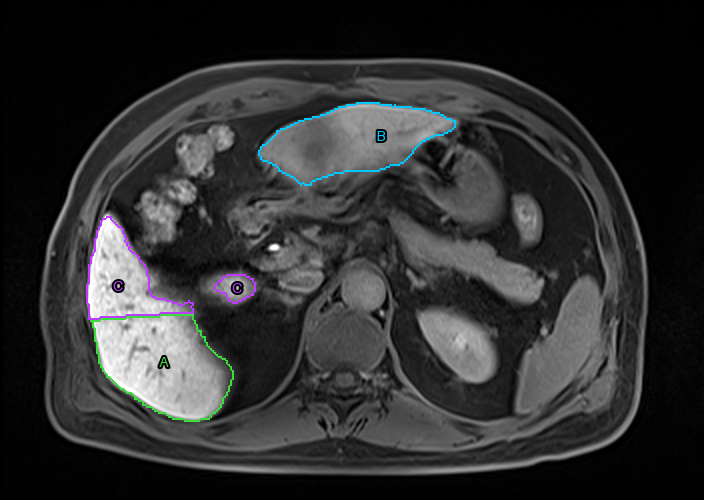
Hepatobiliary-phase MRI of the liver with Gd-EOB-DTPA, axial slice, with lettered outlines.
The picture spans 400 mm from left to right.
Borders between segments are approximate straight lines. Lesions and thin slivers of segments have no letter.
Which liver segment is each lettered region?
A: segment VI (right posterior section, inferior)
B: segment III (left lateral section, inferior)
C: segment V (right anterior section, inferior)